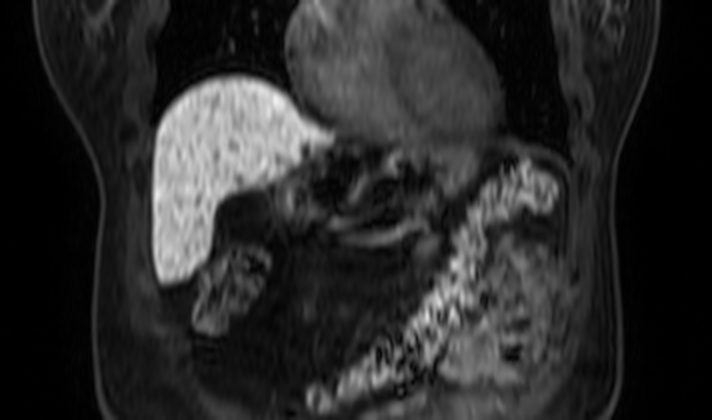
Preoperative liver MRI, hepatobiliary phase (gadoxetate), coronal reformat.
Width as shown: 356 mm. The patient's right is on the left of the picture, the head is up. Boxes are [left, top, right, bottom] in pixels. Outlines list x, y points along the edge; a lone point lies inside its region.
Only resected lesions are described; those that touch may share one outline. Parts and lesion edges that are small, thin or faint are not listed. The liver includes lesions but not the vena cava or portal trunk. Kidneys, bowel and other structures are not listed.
The liver occupies outline 211,80 260,80 280,92 303,120 326,132 329,142 316,151 305,151 292,167 260,187 245,187 223,195 215,209 211,246 205,258 180,279 163,283 156,270 152,242 156,137 172,105.